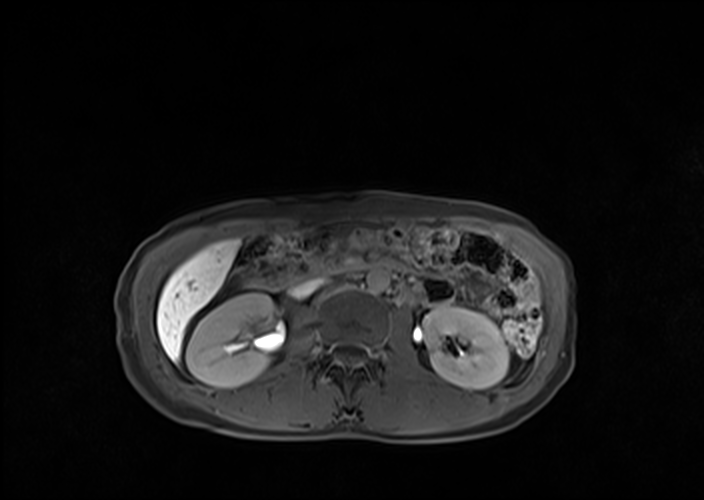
Gadoxetic acid (Gd-EOB-DTPA) enhanced liver MRI, hepatobiliary phase, axial slice.
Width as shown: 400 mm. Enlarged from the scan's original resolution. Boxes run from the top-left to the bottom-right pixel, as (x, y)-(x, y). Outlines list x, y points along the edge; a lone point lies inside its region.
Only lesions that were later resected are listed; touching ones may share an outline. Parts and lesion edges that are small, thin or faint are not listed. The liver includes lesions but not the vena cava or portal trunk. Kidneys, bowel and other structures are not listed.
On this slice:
- Liver: outline (230, 238) (241, 238) (241, 247) (233, 254) (217, 293) (187, 320) (179, 361) (172, 361) (158, 333) (160, 294) (172, 274) (190, 256)
- Right paraspinal muscle group (erector spinae): (214, 372)-(341, 425)
- Left paraspinal muscle group (erector spinae): (354, 376)-(487, 431)
No resected lesion lies on this slice.